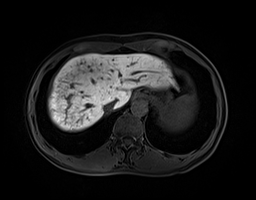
Liver MRI in the hepatobiliary phase after gadoxetic acid, axial image.
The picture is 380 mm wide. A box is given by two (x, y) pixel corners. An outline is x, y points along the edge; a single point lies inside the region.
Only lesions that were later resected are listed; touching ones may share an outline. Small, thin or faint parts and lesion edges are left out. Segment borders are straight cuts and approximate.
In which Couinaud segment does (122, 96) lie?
Couinaud segment I.
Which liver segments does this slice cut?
Couinaud segments I, II, IV, VII and VIII.
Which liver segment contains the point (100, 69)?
Couinaud segment IV.
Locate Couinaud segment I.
Outline (116, 90) (130, 90) (129, 98) (124, 104) (119, 107) (115, 107) (117, 99) (113, 98) (113, 93).
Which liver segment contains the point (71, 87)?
Couinaud segment VIII.
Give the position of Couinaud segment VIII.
Outline (65, 64) (79, 70) (104, 92) (112, 97) (112, 99) (103, 105) (49, 104) (49, 99) (53, 90) (54, 80).